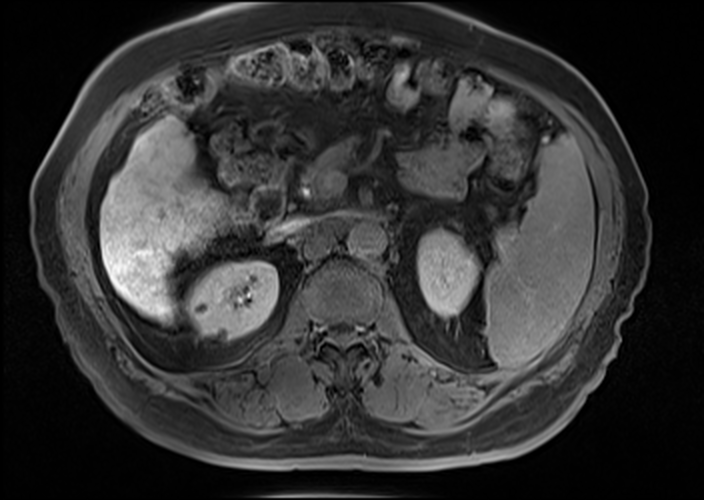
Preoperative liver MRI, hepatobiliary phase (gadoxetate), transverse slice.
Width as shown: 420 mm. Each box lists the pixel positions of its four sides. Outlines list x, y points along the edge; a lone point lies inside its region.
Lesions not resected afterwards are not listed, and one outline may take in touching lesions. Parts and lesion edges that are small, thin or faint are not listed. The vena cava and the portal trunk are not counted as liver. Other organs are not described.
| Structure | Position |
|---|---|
| liver | left=100, top=116, right=205, bottom=321 |
| spleen | left=488, top=138, right=593, bottom=363 |
| right paraspinal muscle group (erector spinae) | left=212, top=358, right=333, bottom=425 |
| left paraspinal muscle group (erector spinae) | left=356, top=358, right=485, bottom=427 |